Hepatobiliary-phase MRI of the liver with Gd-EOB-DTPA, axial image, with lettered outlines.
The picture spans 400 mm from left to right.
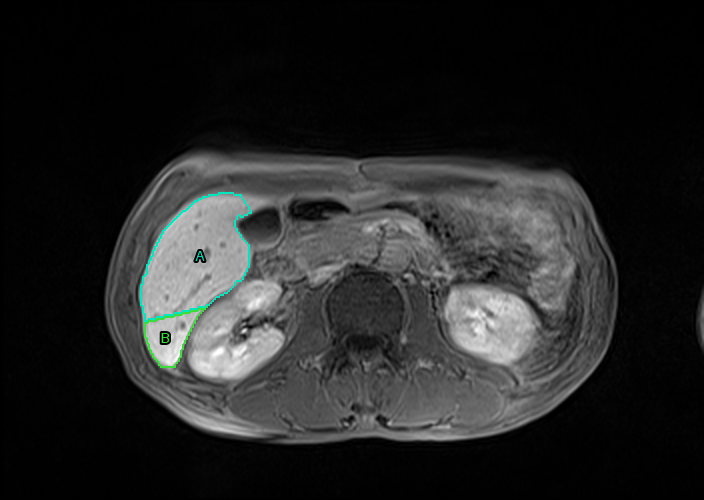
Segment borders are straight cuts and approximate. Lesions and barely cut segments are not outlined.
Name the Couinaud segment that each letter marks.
A: Couinaud segment V
B: Couinaud segment VI